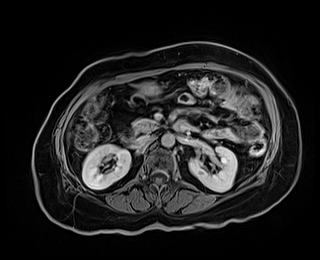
Hepatobiliary-phase MRI of the liver with Gd-EOB-DTPA, transverse slice.
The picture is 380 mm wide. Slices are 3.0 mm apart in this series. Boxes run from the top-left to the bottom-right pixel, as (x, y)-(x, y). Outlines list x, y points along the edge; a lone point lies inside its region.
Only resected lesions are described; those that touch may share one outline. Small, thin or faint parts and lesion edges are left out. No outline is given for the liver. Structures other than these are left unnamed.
The right paraspinal muscle group (erector spinae) is seen at outline (134, 189) (137, 189) (143, 194) (149, 190) (153, 192) (155, 200) (153, 203) (148, 205) (146, 210) (134, 210) (133, 213) (125, 212) (114, 208) (106, 201) (106, 196) (120, 194) (127, 195). The left paraspinal muscle group (erector spinae) lies at outline (167, 190) (173, 194) (180, 190) (186, 190) (196, 196) (210, 196) (214, 198) (214, 202) (209, 207) (193, 213) (184, 214) (181, 208) (172, 213) (168, 213) (165, 210) (165, 204) (162, 202) (162, 195).